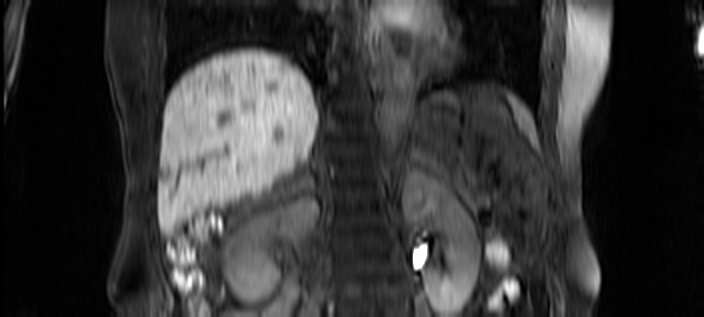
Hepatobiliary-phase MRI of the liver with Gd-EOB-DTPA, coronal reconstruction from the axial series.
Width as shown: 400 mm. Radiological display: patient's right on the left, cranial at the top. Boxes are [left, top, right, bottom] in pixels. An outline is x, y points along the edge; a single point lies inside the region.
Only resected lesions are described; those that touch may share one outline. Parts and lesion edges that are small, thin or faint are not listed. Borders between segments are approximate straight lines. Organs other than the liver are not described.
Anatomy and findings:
- S6: outline 164,127 313,127 313,135 305,157 297,157 291,172 283,173 268,189 255,189 253,194 241,194 238,200 221,200 218,205 193,210 173,231 162,231 158,220 158,170 162,167
- S7: outline 223,53 276,53 286,63 292,63 309,85 317,112 315,125 164,126 168,101 180,80 191,69 198,69 201,63 209,63 211,58 220,58
- Focal liver lesion: outline 161,169 168,169 171,175 171,178 170,179 165,179 163,181 163,183 162,183 160,178 160,170; located in S6; longest diameter 8 mm here; hypointense to the surrounding liver